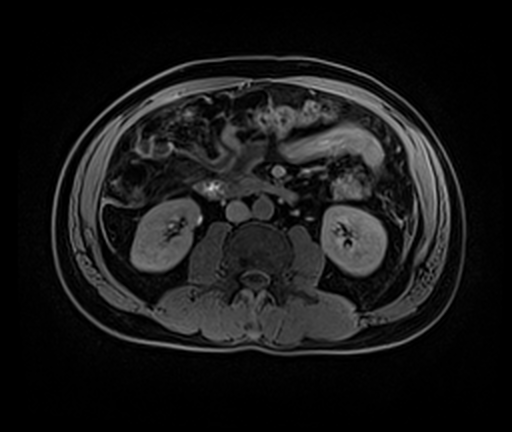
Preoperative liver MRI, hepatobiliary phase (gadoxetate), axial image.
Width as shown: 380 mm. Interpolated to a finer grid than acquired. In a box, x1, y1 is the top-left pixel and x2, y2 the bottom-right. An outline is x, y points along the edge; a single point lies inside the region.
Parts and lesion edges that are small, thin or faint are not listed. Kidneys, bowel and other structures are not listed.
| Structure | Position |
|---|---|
| right back muscle group (paraspinal) | outline 208,292 217,292 217,299 222,304 237,304 241,300 245,306 243,333 239,339 208,339 202,333 201,327 195,333 178,333 170,331 156,321 154,312 168,302 188,296 195,300 |
| left back muscle group (paraspinal) | outline 296,298 301,298 306,306 325,304 339,310 357,322 357,331 337,339 307,335 299,341 268,339 260,321 262,312 270,304 285,308 |